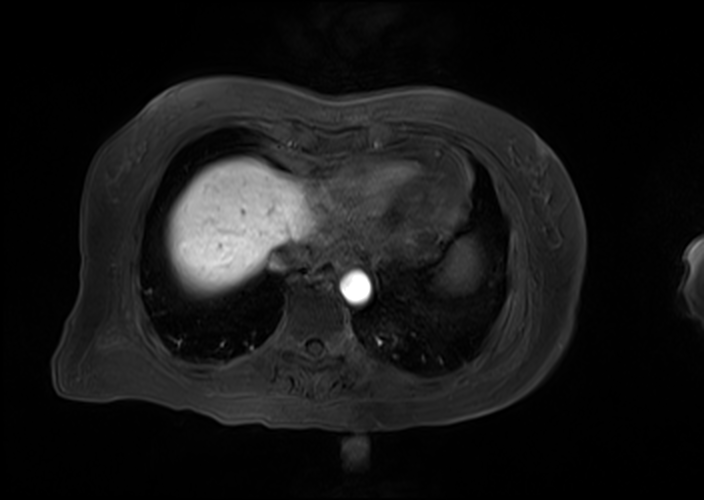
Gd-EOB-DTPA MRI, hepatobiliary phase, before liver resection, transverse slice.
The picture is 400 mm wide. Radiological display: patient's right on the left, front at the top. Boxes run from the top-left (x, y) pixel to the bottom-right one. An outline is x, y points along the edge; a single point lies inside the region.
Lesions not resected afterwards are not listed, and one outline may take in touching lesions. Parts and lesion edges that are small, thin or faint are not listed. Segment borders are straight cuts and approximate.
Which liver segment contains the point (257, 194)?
Segment IV.
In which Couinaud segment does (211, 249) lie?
Segment VIII.
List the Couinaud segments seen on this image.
Segments II, IV and VIII.